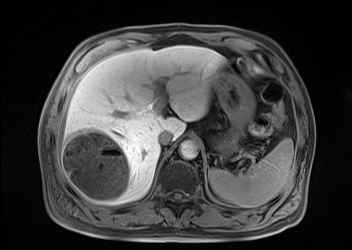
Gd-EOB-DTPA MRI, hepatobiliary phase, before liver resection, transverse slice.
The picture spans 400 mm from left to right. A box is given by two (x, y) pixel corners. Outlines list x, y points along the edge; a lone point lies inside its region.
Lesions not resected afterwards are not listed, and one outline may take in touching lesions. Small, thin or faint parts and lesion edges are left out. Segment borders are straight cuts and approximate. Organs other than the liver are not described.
{"S1": "outline (159, 117) (176, 117) (182, 120) (186, 124) (186, 126) (182, 133) (172, 141) (173, 135) (170, 132) (166, 130) (159, 130) (157, 123)", "S3": "outline (174, 46) (206, 48) (216, 52) (222, 57) (221, 63) (215, 70) (209, 82) (205, 110) (201, 116) (193, 120) (184, 121) (178, 116) (171, 106) (170, 96) (167, 89) (167, 78) (161, 79) (158, 51)", "S4": "outline (142, 49) (149, 49) (157, 51) (158, 53) (160, 79) (154, 83) (154, 97) (152, 103) (152, 109) (158, 116) (156, 120) (157, 127) (160, 132) (158, 134) (100, 63) (118, 54)", "S7": "outline (64, 141) (157, 141) (159, 145) (159, 154) (148, 188) (140, 197) (123, 202) (103, 204) (87, 200) (69, 182) (63, 169) (61, 157)", "S8": "outline (98, 64) (102, 66) (157, 133) (157, 140) (64, 140) (68, 110) (74, 93) (82, 79)", "liver lesion": "outline (83, 131) (100, 132) (110, 136) (119, 143) (129, 161) (130, 175) (127, 189) (115, 200) (95, 200) (85, 196) (71, 184) (68, 174) (63, 169) (61, 158) (67, 140) (71, 136); lying in S7; longest diameter 89 mm here; hypointense to the surrounding liver"}